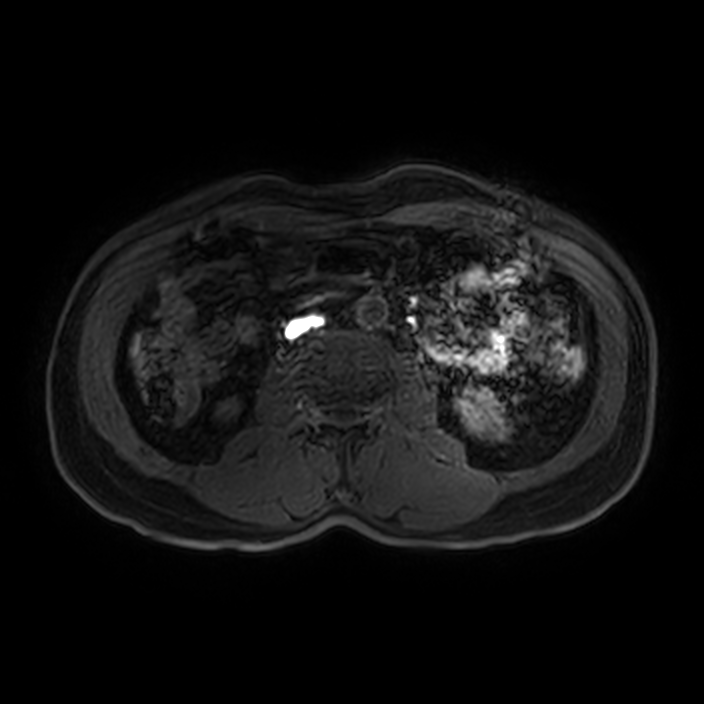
Liver MRI in the hepatobiliary phase after gadoxetic acid, axial slice.
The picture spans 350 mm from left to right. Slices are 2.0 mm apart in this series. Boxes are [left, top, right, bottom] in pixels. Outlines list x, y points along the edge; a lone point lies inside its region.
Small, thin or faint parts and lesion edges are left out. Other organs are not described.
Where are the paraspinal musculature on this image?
Right paraspinal musculature: [196, 436, 339, 521]. Left paraspinal musculature: [356, 430, 497, 527].